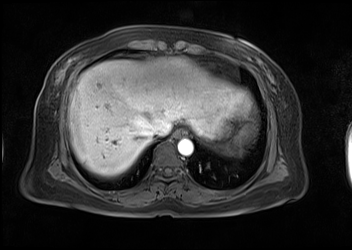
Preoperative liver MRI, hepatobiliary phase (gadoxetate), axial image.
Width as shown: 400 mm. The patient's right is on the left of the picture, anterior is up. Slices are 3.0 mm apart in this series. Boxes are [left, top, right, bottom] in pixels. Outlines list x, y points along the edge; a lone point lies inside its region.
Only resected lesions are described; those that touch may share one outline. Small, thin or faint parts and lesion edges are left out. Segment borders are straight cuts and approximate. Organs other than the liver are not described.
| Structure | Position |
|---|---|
| segment I (caudate lobe) | outline 162,123 171,123 172,124 172,129 171,129 168,132 167,135 157,135 155,133 154,133 154,128 |
| segment II (left lateral section, superior) | outline 174,61 192,65 205,76 218,79 242,90 245,95 249,97 249,112 226,116 214,137 206,137 197,133 185,118 175,118 163,122 169,66 |
| segment IV (left medial section) | outline 108,61 139,62 144,67 154,64 169,63 163,118 161,123 154,127 152,126 106,66 104,63 |
| segment VII (right posterior section, superior) | outline 151,137 151,141 145,144 129,165 121,173 115,176 101,176 91,172 78,160 73,150 74,148 |
| segment VIII (right anterior section, superior) | outline 103,63 151,125 153,128 152,134 150,137 73,148 69,109 70,103 77,89 78,79 89,69 |
| lesion | outline 98,83 100,83 100,84 101,85 101,88 98,88 96,86 96,85; located in segment VIII; longest diameter 7 mm here; hypointense to the surrounding liver |